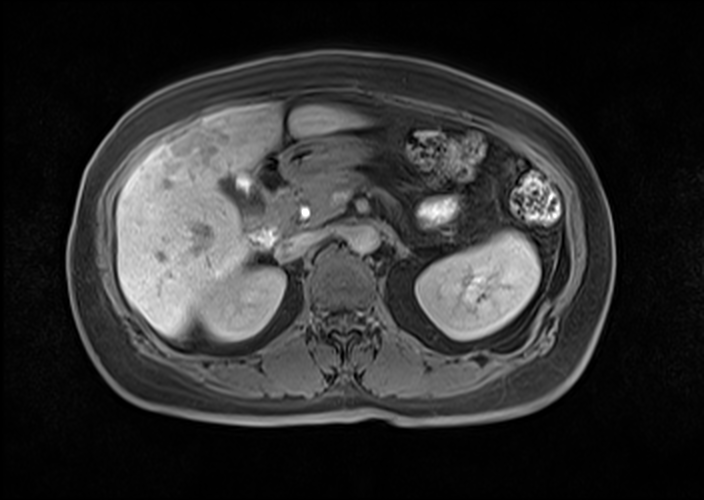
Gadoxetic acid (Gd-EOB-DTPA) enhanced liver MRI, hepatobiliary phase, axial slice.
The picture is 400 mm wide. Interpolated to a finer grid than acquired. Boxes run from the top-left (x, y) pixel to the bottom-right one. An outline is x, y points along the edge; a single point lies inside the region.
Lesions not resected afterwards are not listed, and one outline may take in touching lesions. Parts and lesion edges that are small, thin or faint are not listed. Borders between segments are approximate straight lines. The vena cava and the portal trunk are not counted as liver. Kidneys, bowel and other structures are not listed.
The liver occupies outline 262,102 281,102 277,147 255,165 230,171 231,177 217,186 217,191 237,206 241,229 249,238 245,250 249,255 241,271 228,277 207,303 195,310 179,341 174,341 156,331 122,295 116,235 118,196 150,152 201,128 210,114 228,106 and outline 308,104 337,106 348,112 361,114 375,123 349,129 334,129 315,137 294,137 288,129 288,116 294,108. The right paraspinal musculature lies at outline 296,342 312,348 329,346 335,356 331,373 321,376 323,387 307,397 248,393 208,377 210,366 245,366 259,374 260,366 266,360. The left paraspinal musculature occupies outline 382,336 396,348 411,352 421,362 424,374 430,371 430,362 471,364 477,368 477,377 443,393 372,393 362,385 362,374 356,373 350,356 354,346 367,342 375,360. Hepatic lesion: outline 144,172 151,172 153,174 153,181 151,183 144,183 142,181 142,174, lying in segment V, longest diameter 7 mm here.